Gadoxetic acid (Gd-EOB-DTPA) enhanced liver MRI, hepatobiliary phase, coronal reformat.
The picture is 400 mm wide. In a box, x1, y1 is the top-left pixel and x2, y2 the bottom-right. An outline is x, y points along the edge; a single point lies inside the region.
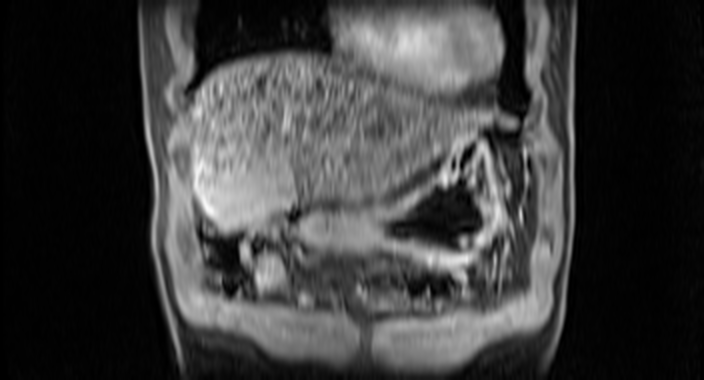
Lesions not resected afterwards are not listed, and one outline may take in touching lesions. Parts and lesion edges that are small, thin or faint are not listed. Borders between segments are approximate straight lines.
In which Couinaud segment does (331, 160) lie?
Segment III (left lateral section, inferior).
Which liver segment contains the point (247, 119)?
Segment IV (left medial section).
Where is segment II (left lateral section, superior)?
Outline 347,79 366,79 369,90 414,90 417,95 438,95 441,106 451,106 453,111 476,111 477,114 461,115 458,126 311,126 311,116 324,116 326,106 342,104.
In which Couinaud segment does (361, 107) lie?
Segment II (left lateral section, superior).
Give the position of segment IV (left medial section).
Outline 251,58 338,63 345,88 340,105 326,105 324,115 311,115 309,125 299,128 295,204 287,207 285,225 215,231 190,188 196,178 190,112 201,84 231,63.
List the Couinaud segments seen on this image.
Segments II, III and IV.
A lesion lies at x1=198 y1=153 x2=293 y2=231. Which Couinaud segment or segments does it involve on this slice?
Segment IV.
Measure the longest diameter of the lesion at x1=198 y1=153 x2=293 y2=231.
About 60 mm.
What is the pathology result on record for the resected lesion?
Hepatocellular carcinoma.